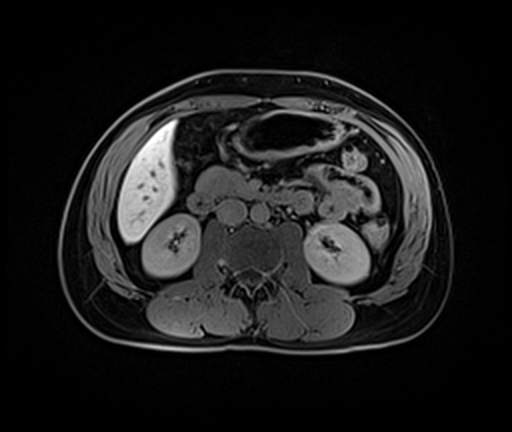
Gd-EOB-DTPA MRI, hepatobiliary phase, before liver resection, transverse slice.
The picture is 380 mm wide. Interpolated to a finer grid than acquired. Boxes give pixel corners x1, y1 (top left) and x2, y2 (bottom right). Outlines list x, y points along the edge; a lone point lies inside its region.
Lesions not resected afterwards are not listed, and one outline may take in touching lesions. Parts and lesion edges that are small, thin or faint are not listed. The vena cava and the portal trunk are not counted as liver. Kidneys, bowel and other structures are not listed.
The liver occupies outline 166,124 173,124 169,144 173,174 171,201 137,241 126,241 118,225 118,200 124,178 136,154. The right paraspinal musculature lies at outline 212,292 221,292 226,300 241,302 245,306 247,319 237,333 204,331 199,337 180,337 173,333 164,333 148,321 150,302 156,298 167,298 172,302 189,302 209,298. The left paraspinal musculature lies at outline 282,290 294,302 304,306 320,302 347,304 353,312 353,321 349,329 327,339 270,335 258,317 258,306 262,302 275,300.
This slice passes through no resected lesion.